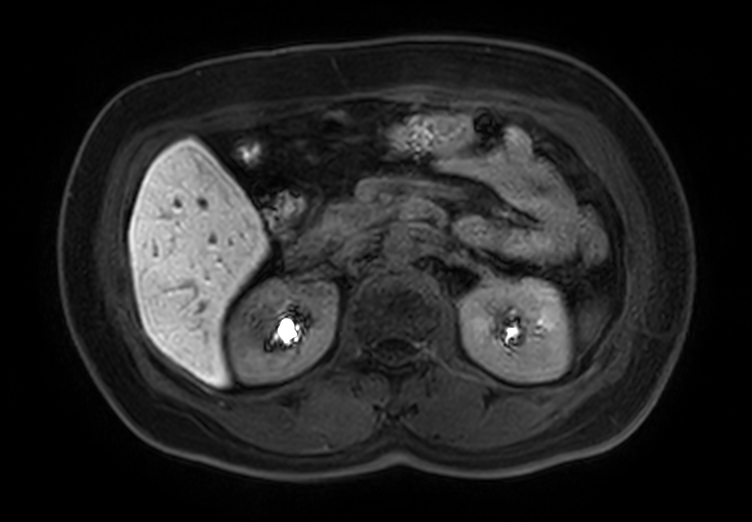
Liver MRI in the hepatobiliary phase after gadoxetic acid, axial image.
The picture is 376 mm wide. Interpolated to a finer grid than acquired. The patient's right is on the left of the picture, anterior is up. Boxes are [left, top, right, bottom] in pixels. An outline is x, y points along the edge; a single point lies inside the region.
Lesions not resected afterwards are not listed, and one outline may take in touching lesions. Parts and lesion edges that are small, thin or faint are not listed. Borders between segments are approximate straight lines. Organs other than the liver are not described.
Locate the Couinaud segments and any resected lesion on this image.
Segment V: [130, 140, 265, 275]. Segment VI lies at [134, 276, 245, 385].